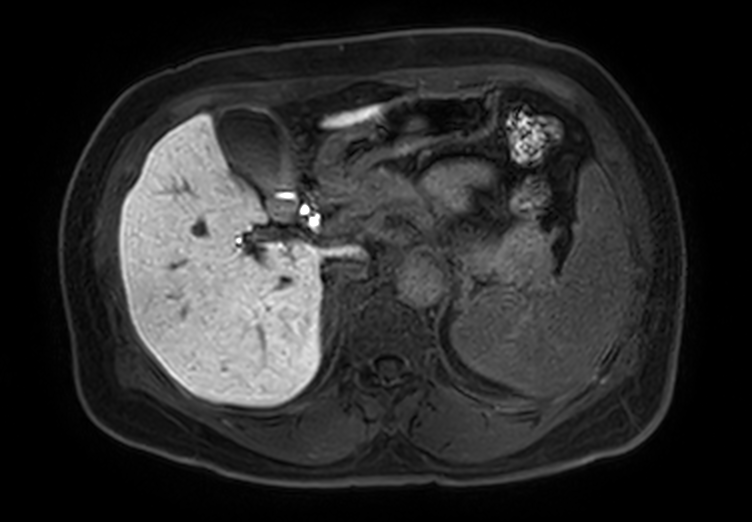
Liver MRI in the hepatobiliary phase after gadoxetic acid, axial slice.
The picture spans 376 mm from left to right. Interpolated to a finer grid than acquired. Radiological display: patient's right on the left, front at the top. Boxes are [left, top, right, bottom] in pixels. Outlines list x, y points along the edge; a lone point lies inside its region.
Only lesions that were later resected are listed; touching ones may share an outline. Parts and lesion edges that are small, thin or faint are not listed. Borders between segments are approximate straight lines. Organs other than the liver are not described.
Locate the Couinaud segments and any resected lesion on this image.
Segment 3 lies at outline 370,106 375,106 377,111 361,121 356,121 349,125 340,125 339,127 326,125 326,120 332,116 337,116 344,112 355,112 356,110 369,108. Segment 5 occupies outline 196,116 211,120 229,173 255,194 263,210 263,221 241,234 237,244 241,251 261,260 270,244 311,246 319,252 319,281 122,273 120,218 124,200 136,185 150,150 168,132. Segment 6 is seen at outline 122,274 319,282 319,361 311,379 295,395 271,405 216,401 190,391 168,373 142,341 130,315.
No lesion that was later resected is cut by this slice.